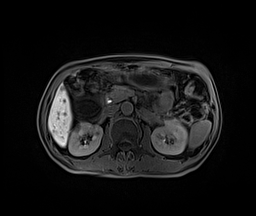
Gadoxetic acid (Gd-EOB-DTPA) enhanced liver MRI, hepatobiliary phase, transverse slice.
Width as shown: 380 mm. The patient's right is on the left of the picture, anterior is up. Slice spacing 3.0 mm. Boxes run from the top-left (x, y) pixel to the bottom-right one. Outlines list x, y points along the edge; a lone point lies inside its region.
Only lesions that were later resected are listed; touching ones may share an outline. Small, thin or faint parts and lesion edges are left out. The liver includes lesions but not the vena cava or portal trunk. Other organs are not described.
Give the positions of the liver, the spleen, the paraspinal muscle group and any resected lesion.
The liver occupies (49, 82) to (70, 146). The spleen lies at (190, 120) to (210, 147). The right paraspinal muscle group is seen at (73, 154) to (123, 169). Left paraspinal muscle group: (129, 155) to (180, 170).
No lesion that was later resected is cut by this slice.